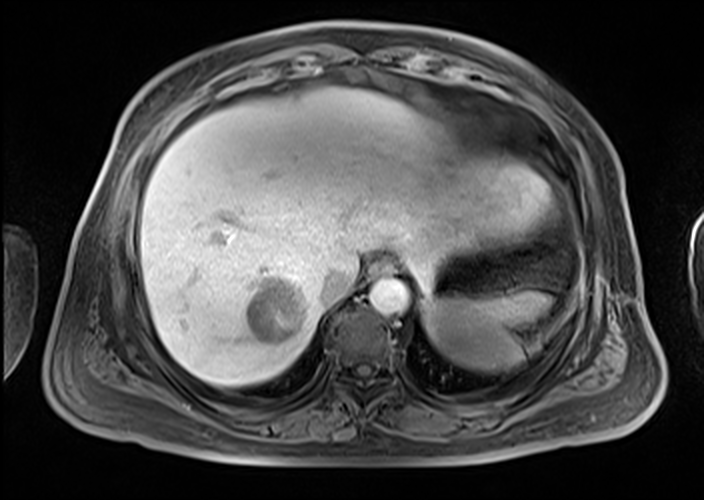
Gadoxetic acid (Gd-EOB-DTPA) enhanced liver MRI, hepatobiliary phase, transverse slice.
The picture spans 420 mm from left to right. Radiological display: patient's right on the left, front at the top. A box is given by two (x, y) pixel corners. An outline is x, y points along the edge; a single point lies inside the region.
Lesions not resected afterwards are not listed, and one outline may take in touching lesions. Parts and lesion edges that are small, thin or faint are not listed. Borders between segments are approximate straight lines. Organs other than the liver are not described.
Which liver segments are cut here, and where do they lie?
Segment I (caudate lobe): (332, 250)-(359, 273). Segment II (left lateral section, superior) is seen at outline (324, 88) (377, 94) (421, 122) (423, 141) (411, 181) (415, 193) (430, 204) (486, 164) (531, 166) (553, 194) (541, 225) (521, 239) (440, 261) (429, 295) (422, 293) (393, 241) (359, 253) (342, 249). Segment IV (left medial section) is seen at outline (320, 88) (323, 88) (321, 97) (343, 240) (343, 247) (333, 255) (322, 253) (276, 223) (275, 219) (256, 211) (227, 189) (214, 185) (166, 153) (188, 126) (216, 110) (240, 102) (285, 98). Segment VII (right posterior section, superior) occupies (152, 294)-(321, 383). Segment VIII (right anterior section, superior): outline (164, 152) (214, 186) (227, 190) (256, 212) (275, 220) (276, 224) (322, 254) (329, 254) (331, 259) (321, 274) (321, 293) (150, 311) (144, 295) (146, 284) (140, 255) (140, 228) (144, 196) (152, 179) (152, 170). Hepatic lesion: (244, 274)-(305, 341), in segment VII, extending into segment VIII, measuring 44 mm on this slice, hypointense to the surrounding liver.